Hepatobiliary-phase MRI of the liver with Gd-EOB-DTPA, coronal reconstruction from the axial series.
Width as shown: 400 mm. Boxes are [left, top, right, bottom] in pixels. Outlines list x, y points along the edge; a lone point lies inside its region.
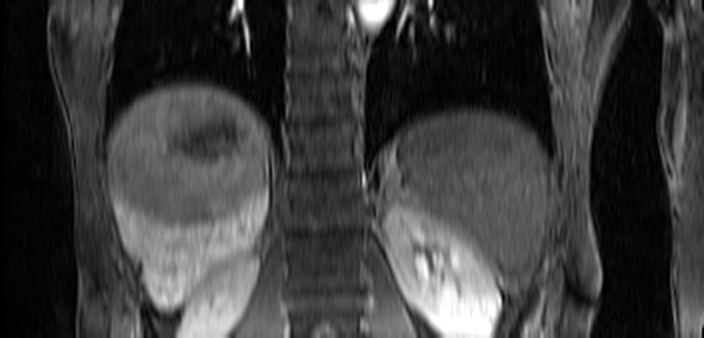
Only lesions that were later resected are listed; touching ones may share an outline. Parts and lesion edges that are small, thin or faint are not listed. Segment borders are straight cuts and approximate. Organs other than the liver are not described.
S6: (176, 240). S7 lies at (189, 144). The hepatic lesion lies at [110, 90, 269, 226], lying in S7, extending into S6, 98 mm across on this slice, darker than the surrounding parenchyma.